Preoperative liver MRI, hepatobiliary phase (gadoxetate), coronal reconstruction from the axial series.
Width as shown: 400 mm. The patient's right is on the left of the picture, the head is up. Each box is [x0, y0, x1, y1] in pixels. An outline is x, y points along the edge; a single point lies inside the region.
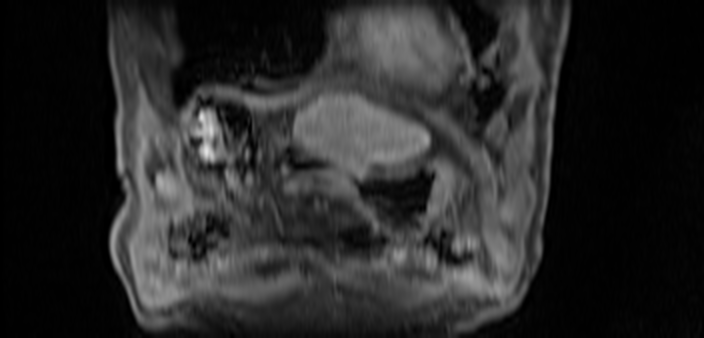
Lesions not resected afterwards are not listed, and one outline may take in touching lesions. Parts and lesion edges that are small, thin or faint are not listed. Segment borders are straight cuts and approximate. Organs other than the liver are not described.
{"S2": "[296, 100, 409, 126]", "S3": "[294, 126, 429, 173]"}
No resected lesion lies on this slice.